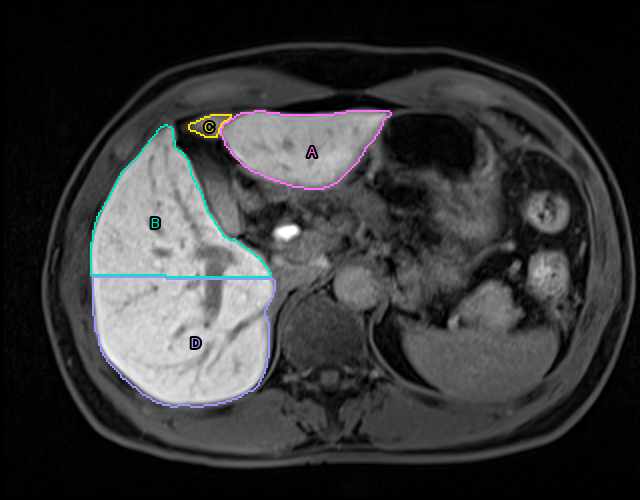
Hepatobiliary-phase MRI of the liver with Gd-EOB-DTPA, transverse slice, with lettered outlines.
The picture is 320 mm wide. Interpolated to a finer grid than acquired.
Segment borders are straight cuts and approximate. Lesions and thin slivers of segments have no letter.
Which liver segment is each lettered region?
A: segment III
B: segment V
C: segment IV
D: segment VI